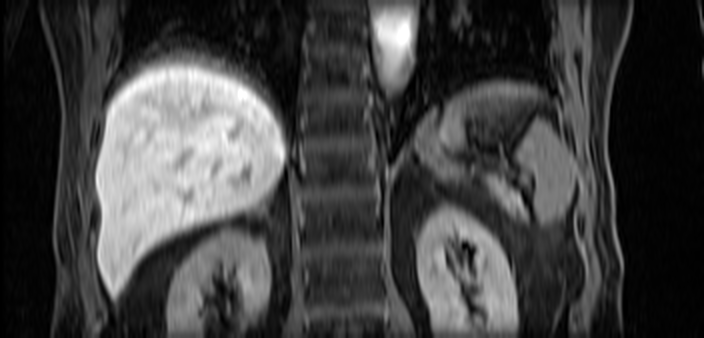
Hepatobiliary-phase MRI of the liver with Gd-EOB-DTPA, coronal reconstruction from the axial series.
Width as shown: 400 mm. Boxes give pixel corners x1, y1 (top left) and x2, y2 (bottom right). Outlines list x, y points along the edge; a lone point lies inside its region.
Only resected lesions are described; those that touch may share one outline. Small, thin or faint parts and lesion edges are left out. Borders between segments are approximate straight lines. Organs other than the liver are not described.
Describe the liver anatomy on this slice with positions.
Couinaud segment V: (109, 167). Couinaud segment VI: (172, 192). Couinaud segment VII lies at (206, 108). Couinaud segment VIII is seen at (120, 136).